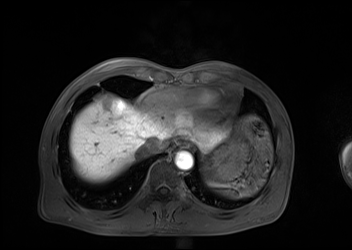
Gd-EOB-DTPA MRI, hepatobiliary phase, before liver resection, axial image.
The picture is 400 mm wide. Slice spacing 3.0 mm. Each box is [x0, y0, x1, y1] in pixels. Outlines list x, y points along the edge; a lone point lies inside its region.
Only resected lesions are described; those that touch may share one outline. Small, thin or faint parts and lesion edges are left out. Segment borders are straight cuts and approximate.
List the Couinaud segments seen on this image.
Segments II, IV, VII and VIII.
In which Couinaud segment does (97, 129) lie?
Segment VIII (right anterior section, superior).
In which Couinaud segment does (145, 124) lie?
Segment IV (left medial section).
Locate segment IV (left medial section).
Outline 108,94 121,100 140,112 154,116 156,136 149,136 145,139 137,132 99,97.
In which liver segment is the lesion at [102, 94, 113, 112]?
Segment IV, partly also segment VIII.